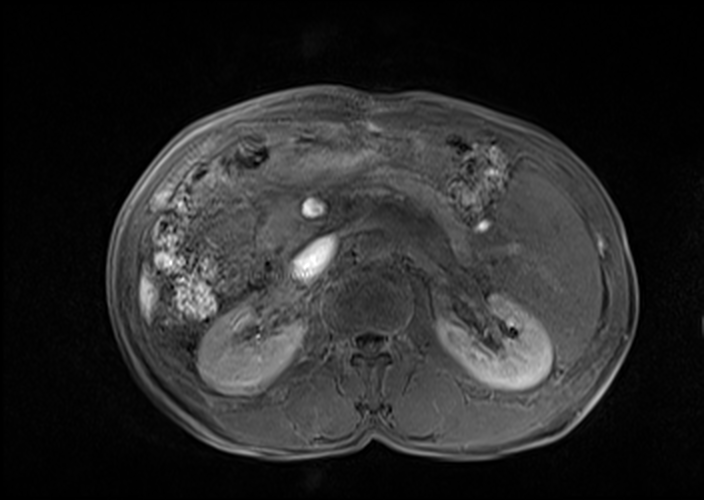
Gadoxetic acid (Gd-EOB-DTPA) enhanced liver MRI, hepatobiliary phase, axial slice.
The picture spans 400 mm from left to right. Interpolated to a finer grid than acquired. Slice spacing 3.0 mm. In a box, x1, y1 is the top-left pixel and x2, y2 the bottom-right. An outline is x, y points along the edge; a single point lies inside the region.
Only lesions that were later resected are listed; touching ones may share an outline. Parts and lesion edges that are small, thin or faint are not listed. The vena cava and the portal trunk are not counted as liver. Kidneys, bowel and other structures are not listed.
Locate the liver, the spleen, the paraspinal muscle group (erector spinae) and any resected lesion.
The liver is seen at x1=140 y1=276 x2=157 y2=325. The spleen lies at x1=498 y1=174 x2=601 y2=363. Right paraspinal muscle group (erector spinae): x1=218 y1=372 x2=361 y2=447. Left paraspinal muscle group (erector spinae): x1=380 y1=364 x2=529 y2=443.
This slice passes through no resected lesion.